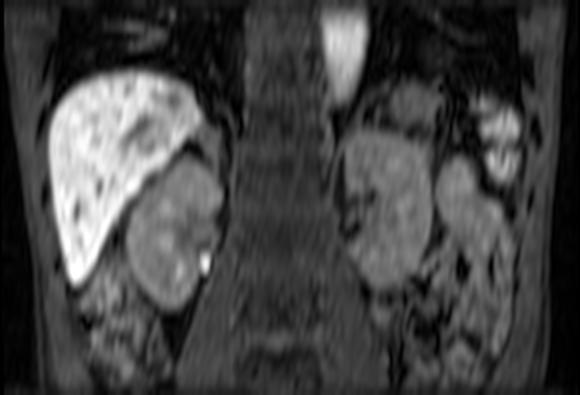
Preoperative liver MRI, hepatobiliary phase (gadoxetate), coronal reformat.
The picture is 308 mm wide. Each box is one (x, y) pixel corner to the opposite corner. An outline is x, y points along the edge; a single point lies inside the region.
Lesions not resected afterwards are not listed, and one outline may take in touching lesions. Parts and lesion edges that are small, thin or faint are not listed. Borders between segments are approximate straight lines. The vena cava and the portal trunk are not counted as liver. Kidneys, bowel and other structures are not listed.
The liver lies at (50, 72) to (199, 282).
No resected lesion lies on this slice.